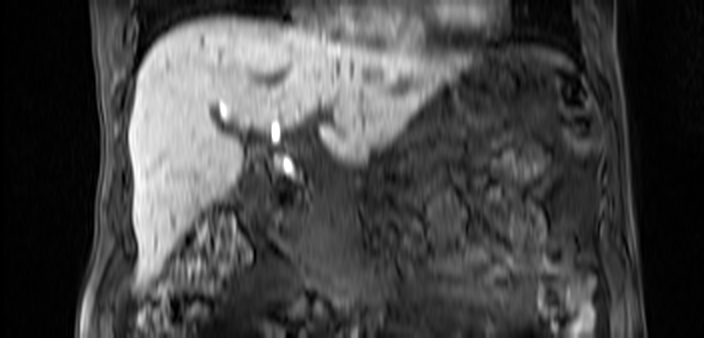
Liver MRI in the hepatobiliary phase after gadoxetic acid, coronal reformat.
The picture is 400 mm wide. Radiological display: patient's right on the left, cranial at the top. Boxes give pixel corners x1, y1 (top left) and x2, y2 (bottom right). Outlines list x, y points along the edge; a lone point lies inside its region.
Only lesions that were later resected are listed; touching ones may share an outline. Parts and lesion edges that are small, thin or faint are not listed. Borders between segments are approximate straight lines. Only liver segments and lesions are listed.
Couinaud segment I is seen at outline 321,121 334,121 335,125 341,128 345,137 360,137 363,143 369,143 369,162 341,163 338,157 334,157 334,154 328,151 326,143 322,141 318,130. Couinaud segment II is seen at outline 331,42 363,53 423,48 429,58 469,56 460,73 417,107 402,131 343,131 322,115 328,109 326,96 338,88 332,80 342,77. Couinaud segment III is seen at outline 344,132 399,132 399,135 392,142 386,142 384,147 370,147 370,143 363,142 360,136 345,136. Couinaud segment IV: outline 238,16 274,21 329,43 341,77 331,80 337,88 325,96 327,109 321,115 300,126 276,125 280,80 290,59 261,57 250,33 236,25. Couinaud segment V lies at outline 128,132 231,132 245,149 245,167 235,175 229,194 215,194 212,200 197,207 193,220 165,254 161,267 155,268 144,284 136,283 140,249 134,230 134,175. Couinaud segment VIII: outline 197,16 237,16 235,25 249,33 251,46 261,58 289,59 289,67 279,80 275,117 275,125 289,127 288,131 128,131 136,75 148,48 171,26 194,21.
No lesion that was later resected is cut by this slice.